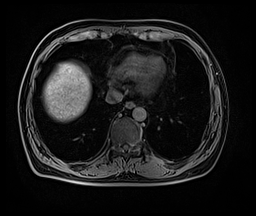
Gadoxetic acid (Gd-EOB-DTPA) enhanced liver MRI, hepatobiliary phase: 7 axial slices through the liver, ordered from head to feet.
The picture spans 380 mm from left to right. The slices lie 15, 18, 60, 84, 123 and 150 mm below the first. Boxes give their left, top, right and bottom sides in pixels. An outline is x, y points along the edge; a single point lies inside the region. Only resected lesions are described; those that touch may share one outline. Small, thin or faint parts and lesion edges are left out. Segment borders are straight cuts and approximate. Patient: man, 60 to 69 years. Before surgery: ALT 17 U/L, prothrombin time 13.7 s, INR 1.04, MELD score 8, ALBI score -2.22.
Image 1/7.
Shows segments IV, VII and VIII.
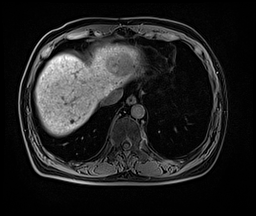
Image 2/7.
Shows segments II, IV, VII and VIII. Lesion at left=106, top=53, right=133, bottom=76, in segment II, longest diameter 44 mm here, hypointense to the surrounding liver.
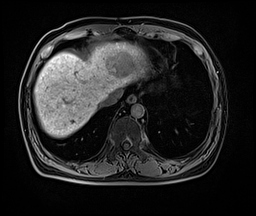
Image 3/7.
Shows segments II, IV, VII and VIII. Lesion at left=103, top=52, right=133, bottom=77, lying in segment II, measuring 47 mm on this slice, hypointense relative to the liver.
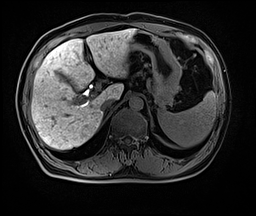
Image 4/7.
Shows segments I, III, IV, V and VI.
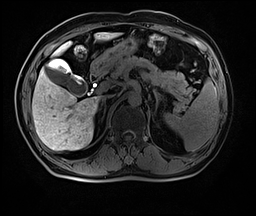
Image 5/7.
Shows segments III, IV, V and VI.
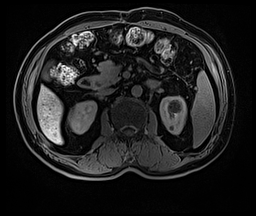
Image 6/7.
Shows the liver.
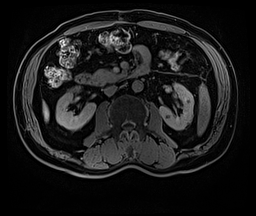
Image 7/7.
Shows the liver.
Overall: lesion in segment II, up to 47 mm across; later resected. Pathology after resection: hepatocellular carcinoma. Pathology of the surrounding liver: fibrosis or cirrhosis.
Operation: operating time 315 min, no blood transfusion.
No post-hepatectomy liver failure of grade B or C was recorded.